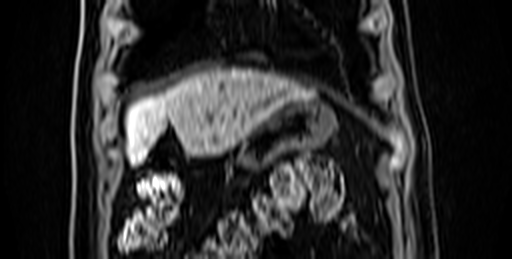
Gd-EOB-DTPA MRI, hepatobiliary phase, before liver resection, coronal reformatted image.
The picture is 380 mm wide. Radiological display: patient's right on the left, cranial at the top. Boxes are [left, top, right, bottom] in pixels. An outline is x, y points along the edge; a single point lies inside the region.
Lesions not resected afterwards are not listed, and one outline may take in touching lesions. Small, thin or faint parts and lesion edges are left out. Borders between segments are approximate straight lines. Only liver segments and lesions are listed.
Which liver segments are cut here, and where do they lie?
Segment 2 occupies outline 216,69 257,69 259,73 278,73 281,77 296,81 305,89 312,89 315,95 310,100 291,100 289,104 281,104 276,109 186,108 204,87 210,73 214,73. Segment 3 occupies outline 181,109 274,109 275,112 271,112 246,137 240,137 230,149 224,149 222,153 206,153 204,157 199,157 197,153 186,152 172,124 172,118. Segment 4 occupies outline 195,73 209,73 203,87 185,108 181,108 167,122 163,132 155,138 145,156 140,161 131,161 128,156 126,132 126,114 130,106 143,97 154,97 157,93 164,93.